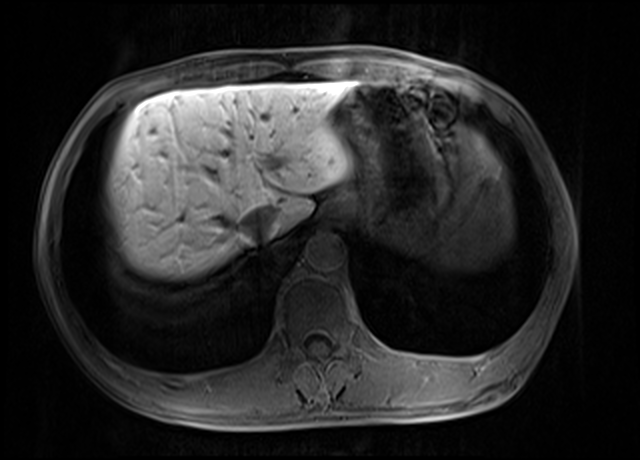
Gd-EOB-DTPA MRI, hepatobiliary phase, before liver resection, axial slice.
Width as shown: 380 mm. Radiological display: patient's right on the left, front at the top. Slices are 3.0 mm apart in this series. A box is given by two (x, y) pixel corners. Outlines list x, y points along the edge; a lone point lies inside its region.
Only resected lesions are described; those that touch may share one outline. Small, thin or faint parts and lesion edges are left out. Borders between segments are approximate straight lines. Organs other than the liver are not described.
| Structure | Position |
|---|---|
| Couinaud segment I | (290, 209) |
| Couinaud segment II | (298, 153) |
| Couinaud segment IV | (214, 125) |
| Couinaud segment VII | (181, 249) |
| Couinaud segment VIII | (153, 180) |